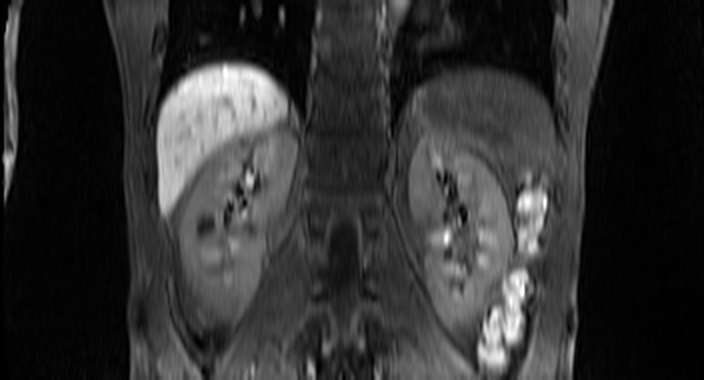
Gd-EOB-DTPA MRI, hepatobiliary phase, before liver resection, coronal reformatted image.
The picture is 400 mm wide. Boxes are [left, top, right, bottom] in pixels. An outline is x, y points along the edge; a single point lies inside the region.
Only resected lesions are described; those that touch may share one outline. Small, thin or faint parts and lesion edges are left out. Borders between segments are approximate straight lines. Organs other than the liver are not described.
Couinaud segment VI occupies outline 156,148 217,148 197,164 193,178 179,191 167,215 162,215 158,204. Couinaud segment VII occupies outline 207,63 252,63 285,96 281,120 264,131 235,131 231,141 225,141 222,147 156,147 160,101 185,74 190,74 192,69 204,69.
No lesion that was later resected is cut by this slice.